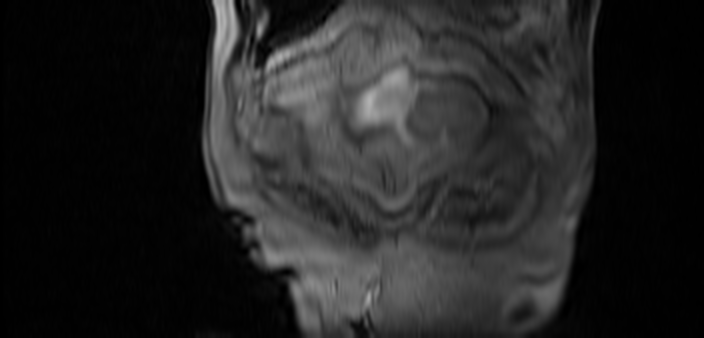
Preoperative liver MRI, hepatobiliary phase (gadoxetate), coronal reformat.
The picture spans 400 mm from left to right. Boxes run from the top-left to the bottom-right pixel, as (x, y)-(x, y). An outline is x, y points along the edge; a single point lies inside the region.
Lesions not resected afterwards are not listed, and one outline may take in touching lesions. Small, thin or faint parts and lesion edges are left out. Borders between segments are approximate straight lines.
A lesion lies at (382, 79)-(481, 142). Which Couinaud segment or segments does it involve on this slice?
Segments 2 and 3.
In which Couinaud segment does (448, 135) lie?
Segment 3.
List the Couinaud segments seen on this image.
Segments 2 and 3.
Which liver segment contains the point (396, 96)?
Segment 2.